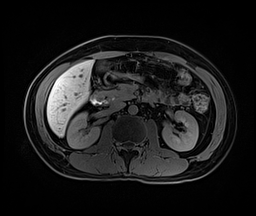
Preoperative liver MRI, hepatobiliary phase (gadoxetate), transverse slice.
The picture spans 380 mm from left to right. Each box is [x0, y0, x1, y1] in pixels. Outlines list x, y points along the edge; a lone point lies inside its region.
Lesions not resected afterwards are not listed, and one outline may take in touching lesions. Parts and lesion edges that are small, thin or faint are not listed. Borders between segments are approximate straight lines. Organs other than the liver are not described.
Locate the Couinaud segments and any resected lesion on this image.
Segment V: outline 88,60 92,60 93,63 89,76 88,95 85,100 80,105 48,101 50,93 56,80 71,67. Segment VI: outline 48,102 78,105 79,106 69,117 64,129 64,133 62,136 59,136 56,133 55,133 55,132 51,128 49,124 48,117 47,116 47,104.
This slice passes through no resected lesion.